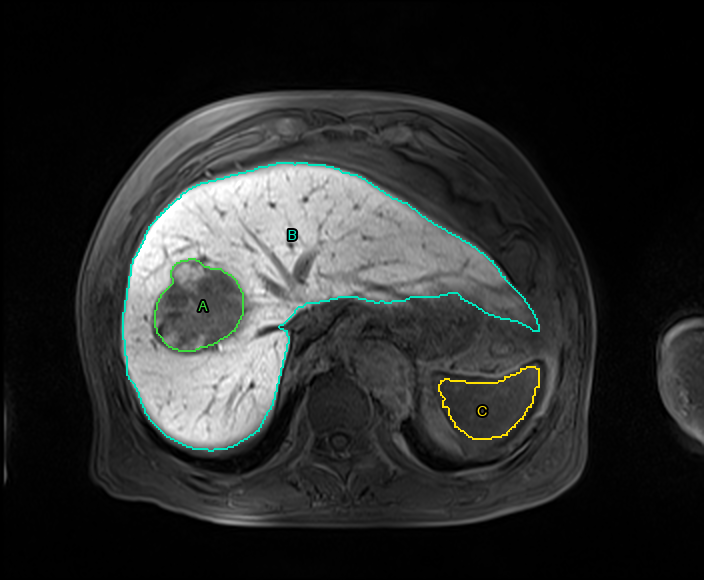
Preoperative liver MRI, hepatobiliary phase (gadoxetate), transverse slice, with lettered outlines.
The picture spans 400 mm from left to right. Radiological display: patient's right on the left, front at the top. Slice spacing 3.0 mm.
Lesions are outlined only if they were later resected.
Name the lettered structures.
A: liver lesion (later resected)
B: liver
C: spleen